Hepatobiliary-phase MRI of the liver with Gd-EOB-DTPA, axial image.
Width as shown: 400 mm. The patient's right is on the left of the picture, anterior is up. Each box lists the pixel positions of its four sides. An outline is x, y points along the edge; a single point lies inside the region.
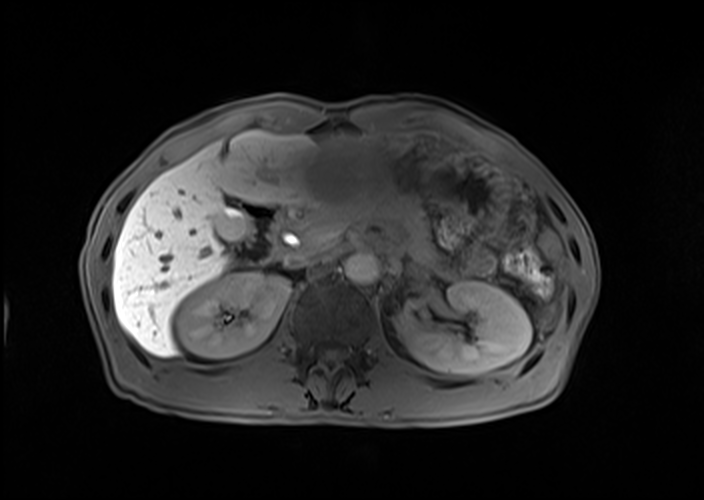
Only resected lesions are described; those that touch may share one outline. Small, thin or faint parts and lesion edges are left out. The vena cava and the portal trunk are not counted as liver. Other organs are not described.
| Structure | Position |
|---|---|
| liver | outline (252, 128) (310, 140) (379, 134) (389, 150) (393, 183) (377, 205) (363, 211) (279, 201) (256, 205) (235, 193) (224, 195) (213, 214) (213, 235) (223, 246) (227, 267) (177, 304) (171, 335) (179, 355) (154, 355) (120, 327) (114, 309) (114, 246) (126, 218) (160, 174) (210, 142) |
| spleen | left=540, top=228, right=559, bottom=261 |
| right back muscle group (paraspinal) | left=160, top=364, right=323, bottom=409 |
| left back muscle group (paraspinal) | left=334, top=370, right=497, bottom=413 |
| liver lesion | left=298, top=132, right=395, bottom=207; 56 mm across on this slice; darker than the surrounding parenchyma |